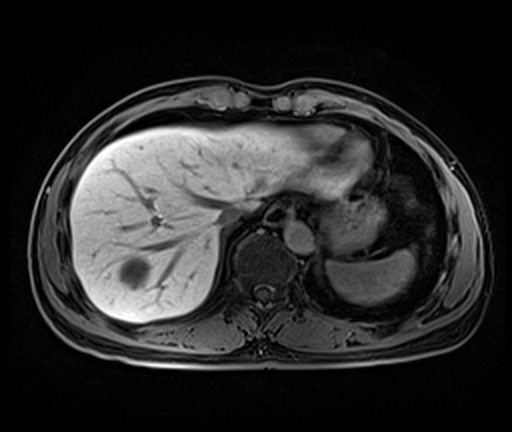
Gd-EOB-DTPA MRI, hepatobiliary phase, before liver resection, transverse slice.
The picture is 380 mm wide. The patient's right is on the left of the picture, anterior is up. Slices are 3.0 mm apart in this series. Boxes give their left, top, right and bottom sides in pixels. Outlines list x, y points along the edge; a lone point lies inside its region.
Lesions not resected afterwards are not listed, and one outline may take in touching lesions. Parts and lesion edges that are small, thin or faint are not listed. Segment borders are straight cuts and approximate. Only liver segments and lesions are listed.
{"segment 1": "outline (244, 198) (257, 198) (259, 200) (259, 205) (253, 211) (248, 211) (247, 209) (238, 207) (236, 202) (238, 200) (243, 200)", "segment 2": "outline (238, 126) (261, 126) (291, 132) (311, 156) (314, 166) (351, 174) (351, 181) (339, 195) (333, 197) (293, 185) (284, 185) (261, 197) (244, 197) (235, 203) (220, 203) (196, 128) (229, 130)", "segment 4": "outline (152, 128) (195, 128) (219, 205) (100, 153) (120, 138)", "segment 7": "outline (214, 224) (217, 226) (217, 263) (207, 295) (193, 309) (179, 315) (156, 317) (149, 321) (128, 321) (108, 315) (86, 293) (78, 272) (152, 246) (159, 246)", "segment 8": "outline (98, 154) (217, 204) (219, 215) (215, 223) (159, 245) (152, 245) (76, 271) (72, 257) (70, 208) (82, 174)", "lesion": "outline (132, 256) (143, 256) (151, 264) (151, 281) (143, 289) (128, 289) (118, 279) (118, 270) (122, 262); in segment 7; longest diameter 27 mm here; hypointense relative to the liver"}